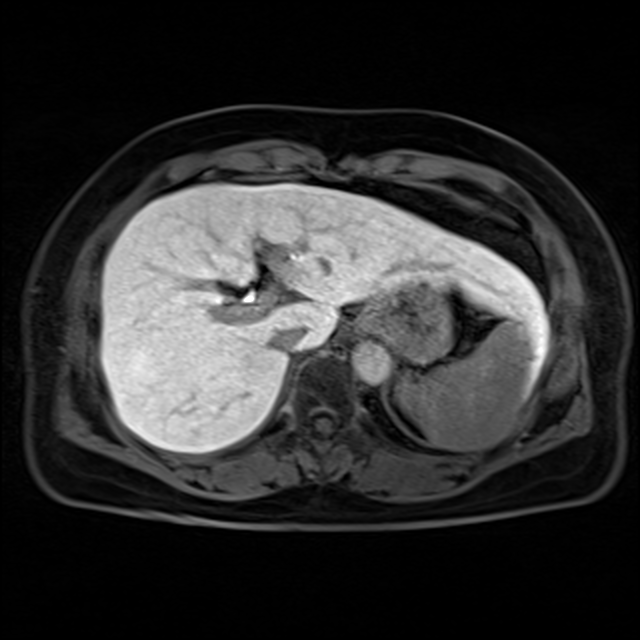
Preoperative liver MRI, hepatobiliary phase (gadoxetate), axial image.
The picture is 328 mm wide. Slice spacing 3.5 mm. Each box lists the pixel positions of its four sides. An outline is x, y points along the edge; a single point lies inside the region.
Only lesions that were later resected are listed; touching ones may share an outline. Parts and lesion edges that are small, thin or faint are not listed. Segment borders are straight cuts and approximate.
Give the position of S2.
Outline (282, 182) (383, 198) (422, 220) (473, 238) (525, 272) (545, 304) (549, 322) (545, 361) (531, 393) (534, 352) (526, 326) (509, 315) (474, 305) (457, 285) (400, 283) (343, 307) (286, 287) (282, 283) (286, 243).
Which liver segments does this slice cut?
S1, S2, S4, S7 and S8.
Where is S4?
Outline (196, 182) (227, 182) (238, 186) (273, 186) (281, 182) (285, 242) (281, 279) (264, 269) (249, 283) (236, 285) (114, 241) (146, 204).
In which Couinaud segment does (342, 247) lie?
S2.